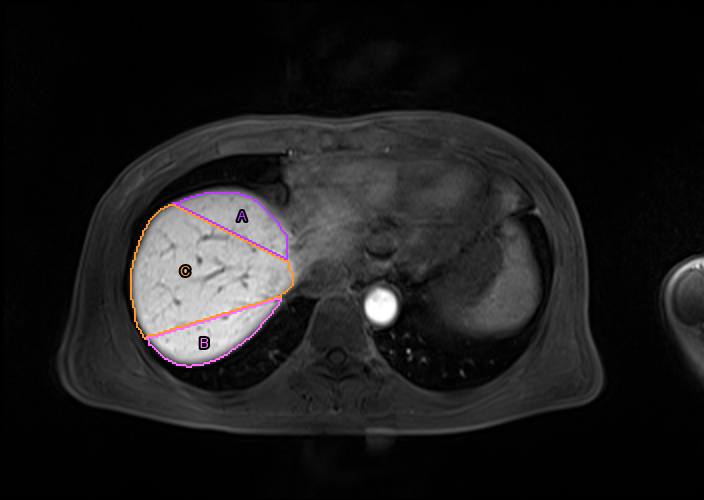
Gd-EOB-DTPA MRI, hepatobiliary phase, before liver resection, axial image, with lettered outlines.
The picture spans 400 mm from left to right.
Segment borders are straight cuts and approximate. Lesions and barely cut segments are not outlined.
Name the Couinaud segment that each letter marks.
A: segment 4
B: segment 7
C: segment 8